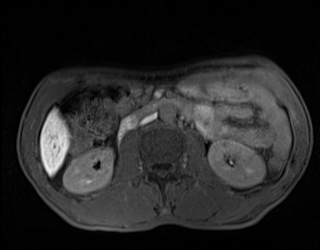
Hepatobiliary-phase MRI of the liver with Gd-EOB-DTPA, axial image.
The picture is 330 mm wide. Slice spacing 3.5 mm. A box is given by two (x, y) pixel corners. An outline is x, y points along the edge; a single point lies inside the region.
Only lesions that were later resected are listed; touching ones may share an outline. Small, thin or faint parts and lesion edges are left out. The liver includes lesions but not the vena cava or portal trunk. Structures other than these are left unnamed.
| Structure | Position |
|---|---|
| liver | outline (53, 107) (56, 107) (62, 116) (68, 130) (70, 143) (68, 144) (67, 151) (59, 169) (51, 177) (47, 174) (42, 161) (40, 144) (41, 129) |
| right paraspinal muscle group | (127, 203) |
| left paraspinal muscle group | (199, 202) |
No lesion that was later resected is cut by this slice.